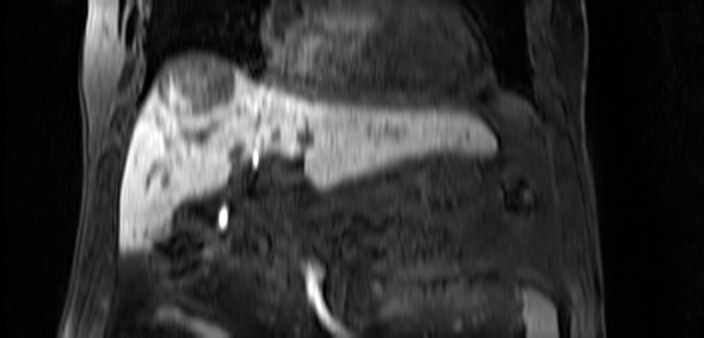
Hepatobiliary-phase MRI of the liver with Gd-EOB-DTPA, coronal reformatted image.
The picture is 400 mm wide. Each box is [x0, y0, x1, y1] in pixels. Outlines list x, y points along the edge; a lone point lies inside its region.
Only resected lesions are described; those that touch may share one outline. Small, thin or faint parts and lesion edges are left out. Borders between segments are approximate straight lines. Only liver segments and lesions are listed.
{"segment II (left lateral section, superior)": "outline 315,105 450,106 453,111 462,111 465,116 480,121 493,133 497,157 423,152 421,157 405,157 402,163 393,163 390,168 306,168 298,143 304,141 308,130 308,112 304,107", "segment III (left lateral section, inferior)": "outline 305,169 377,169 377,172 367,173 364,179 348,179 346,184 333,184 330,189 317,189", "segment IV (left medial section)": "outline 239,79 248,79 251,85 261,85 263,90 276,90 279,95 298,95 301,100 315,101 314,105 303,107 307,112 307,130 303,141 297,143 301,149 299,157 242,157", "segment V (right anterior section, inferior)": "outline 122,180 227,180 227,183 213,189 211,194 193,194 190,200 185,200 175,212 166,237 159,237 148,247 120,252 118,223 122,215", "segment VIII (right anterior section, superior)": "outline 187,53 214,53 217,58 228,58 241,70 243,78 237,80 241,122 239,146 243,149 241,167 231,170 230,179 122,179 132,133 154,80 165,63 170,63 173,58 184,58", "liver lesion": "outline 187,53 214,53 217,58 234,63 241,70 237,75 239,104 223,105 212,115 199,115 196,110 171,110 168,105 161,105 156,91 158,80 164,77 164,64 184,58; located in segment VIII; longest diameter 50 mm here; hypointense to the surrounding liver"}